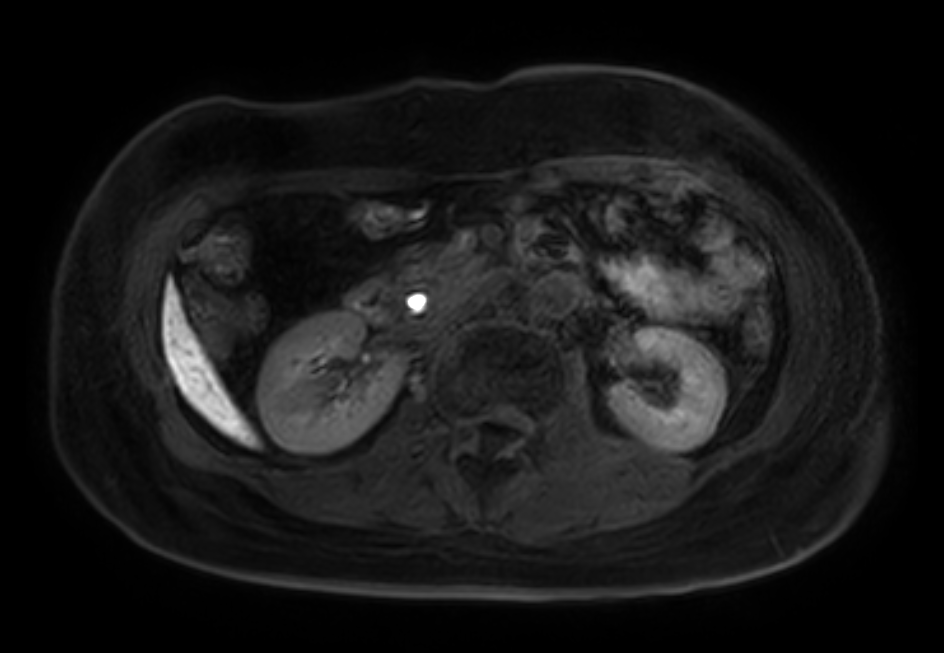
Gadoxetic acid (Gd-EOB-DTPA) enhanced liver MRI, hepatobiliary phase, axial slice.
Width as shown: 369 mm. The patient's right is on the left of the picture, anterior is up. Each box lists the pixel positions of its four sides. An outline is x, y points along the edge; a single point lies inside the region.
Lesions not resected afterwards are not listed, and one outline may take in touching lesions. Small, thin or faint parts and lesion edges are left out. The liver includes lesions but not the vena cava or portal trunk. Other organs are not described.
Located structures:
- Liver: outline (170, 287) (177, 296) (184, 322) (202, 359) (245, 432) (243, 437) (225, 430) (212, 420) (189, 398) (180, 384) (169, 360) (164, 338) (164, 304)
This slice passes through no resected lesion.